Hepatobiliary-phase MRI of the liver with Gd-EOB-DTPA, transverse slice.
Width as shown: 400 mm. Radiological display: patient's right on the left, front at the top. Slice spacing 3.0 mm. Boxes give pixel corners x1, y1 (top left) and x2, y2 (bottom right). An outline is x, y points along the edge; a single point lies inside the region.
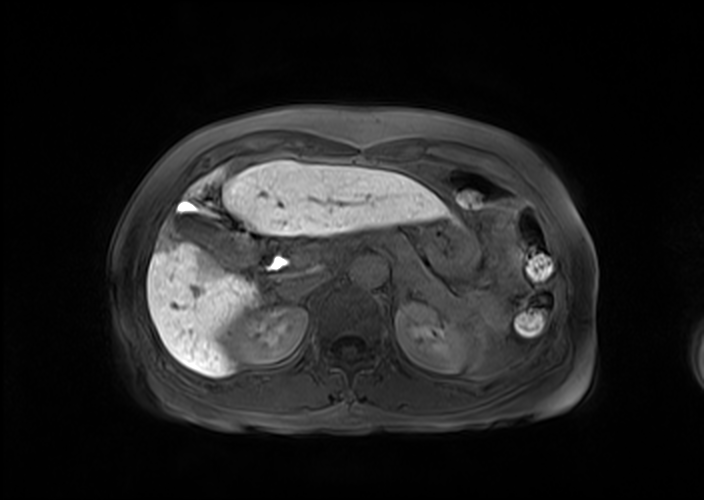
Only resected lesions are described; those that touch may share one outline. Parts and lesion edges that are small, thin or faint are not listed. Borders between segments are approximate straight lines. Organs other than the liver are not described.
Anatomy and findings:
- Couinaud segment III: outline 276,160 399,174 431,192 447,206 449,213 443,217 368,225 325,235 258,233 224,205 222,190 224,184 242,170
- Couinaud segment V: outline 164,222 169,222 188,244 195,246 220,270 249,284 251,295 148,303 148,268
- Couinaud segment VI: outline 238,296 249,296 249,301 217,334 217,345 229,364 229,373 225,375 206,375 176,359 164,345 148,305